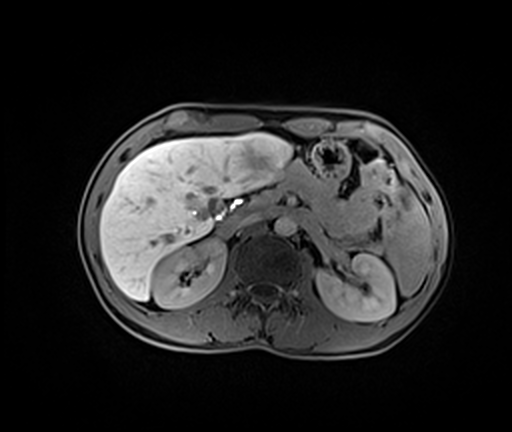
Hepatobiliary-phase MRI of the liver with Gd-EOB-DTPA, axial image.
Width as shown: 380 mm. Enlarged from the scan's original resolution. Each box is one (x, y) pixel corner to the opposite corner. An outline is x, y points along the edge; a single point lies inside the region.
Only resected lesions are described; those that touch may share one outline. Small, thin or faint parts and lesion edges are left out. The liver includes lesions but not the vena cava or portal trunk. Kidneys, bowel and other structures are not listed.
The liver lies at outline 248,134 267,134 289,144 291,153 277,170 277,175 267,183 235,195 224,195 210,187 205,205 195,215 200,220 211,220 211,229 201,237 178,245 155,262 147,299 134,299 124,293 104,261 100,241 102,210 120,172 144,150 164,142 188,138 237,138. The spleen lies at (388, 198) to (433, 297). The right paraspinal musculature occupies (158, 306) to (259, 343). Left paraspinal musculature: (270, 314) to (377, 349).